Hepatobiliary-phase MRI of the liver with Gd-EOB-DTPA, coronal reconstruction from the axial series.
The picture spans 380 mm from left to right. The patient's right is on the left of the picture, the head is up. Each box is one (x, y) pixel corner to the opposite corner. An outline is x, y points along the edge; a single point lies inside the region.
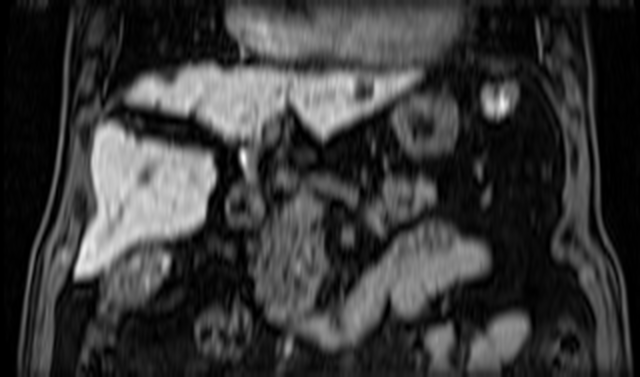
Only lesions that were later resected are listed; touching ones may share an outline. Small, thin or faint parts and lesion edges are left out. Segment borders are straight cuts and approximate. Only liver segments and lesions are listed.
Segment II: outline 309,71 422,71 423,75 416,87 395,93 392,99 377,107 372,117 361,117 358,123 301,123 290,105 292,77 306,77. Segment III: outline 308,124 351,124 351,128 345,129 343,134 335,134 332,140 317,140 314,134 310,134. Segment IV: outline 166,147 200,147 203,153 211,154 217,187 209,195 207,205 200,193 179,193 177,188 169,188 166,178 158,175 158,166 148,163 149,159 162,159 and outline 206,65 219,71 290,71 287,110 244,140 221,140 222,131 206,117 173,117 163,111 162,106 176,104 185,88 200,86 192,78 208,77. Segment V occupies outline 93,153 162,153 147,163 157,166 169,189 200,194 207,216 190,235 178,241 138,241 122,258 105,264 92,282 77,282 80,242 100,204. Segment VIII lies at outline 101,124 122,124 125,130 138,130 143,141 164,141 165,151 91,153 94,131 and outline 185,65 205,65 209,75 193,76 191,80 198,82 199,86 185,87 174,105 130,104 128,95 132,92 134,83 138,82 141,77 170,77 173,71 182,71.